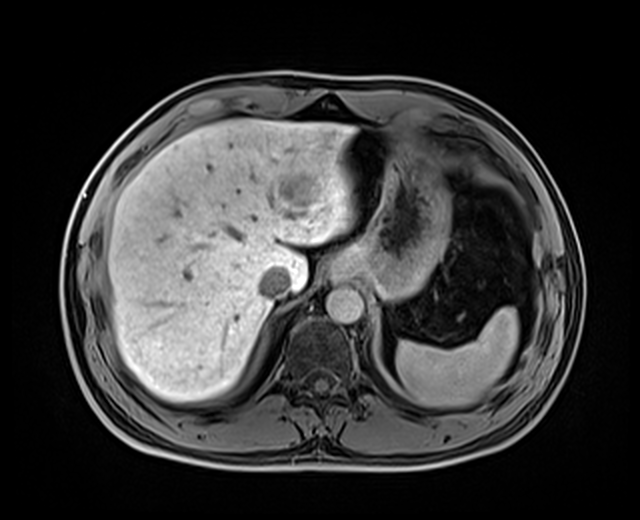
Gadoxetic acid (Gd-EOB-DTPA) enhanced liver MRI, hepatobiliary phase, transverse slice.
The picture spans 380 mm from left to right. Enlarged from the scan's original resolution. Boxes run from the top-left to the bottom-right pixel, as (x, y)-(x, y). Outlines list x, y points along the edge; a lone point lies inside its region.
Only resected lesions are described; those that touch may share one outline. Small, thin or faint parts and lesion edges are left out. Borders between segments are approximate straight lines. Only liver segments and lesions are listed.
Segment I (caudate lobe): outline (274, 244) (287, 244) (307, 260) (307, 279) (299, 291) (292, 289) (290, 276) (285, 269) (268, 267) (266, 254). Segment II (left lateral section, superior): outline (262, 120) (333, 122) (353, 128) (341, 150) (341, 167) (349, 182) (353, 212) (347, 229) (313, 245) (288, 245) (280, 241). Segment IV (left medial section) occupies outline (238, 118) (261, 120) (263, 128) (263, 149) (281, 242) (274, 243) (265, 255) (144, 169) (156, 154) (178, 138) (202, 126). Segment VII (right posterior section, superior) lies at outline (248, 288) (257, 288) (271, 305) (239, 375) (223, 391) (201, 399) (166, 399) (146, 387) (126, 363) (118, 345) (114, 322). Segment VIII (right anterior section, superior) lies at outline (142, 170) (265, 256) (267, 269) (257, 287) (114, 321) (114, 286) (108, 271) (114, 212) (124, 188). The focal liver lesion is seen at outline (298, 168) (315, 172) (323, 178) (317, 203) (307, 209) (290, 207) (274, 195) (274, 186) (278, 178), located in segment II, 31 mm across on this slice.